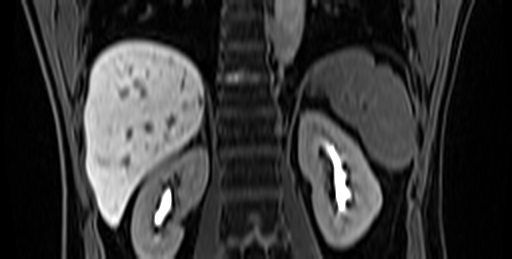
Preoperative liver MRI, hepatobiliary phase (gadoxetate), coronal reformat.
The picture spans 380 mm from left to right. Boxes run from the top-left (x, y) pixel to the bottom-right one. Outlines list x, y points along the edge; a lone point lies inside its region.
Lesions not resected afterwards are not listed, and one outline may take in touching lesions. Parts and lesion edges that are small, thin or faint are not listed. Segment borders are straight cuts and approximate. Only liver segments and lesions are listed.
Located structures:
- S6: outline 86,105 203,106 195,136 157,161 139,179 121,211 116,226 111,226 106,221 86,168
- S7: outline 121,40 150,40 153,45 173,49 175,53 181,53 187,61 191,61 201,78 199,104 86,104 90,74 98,57 112,45 118,45